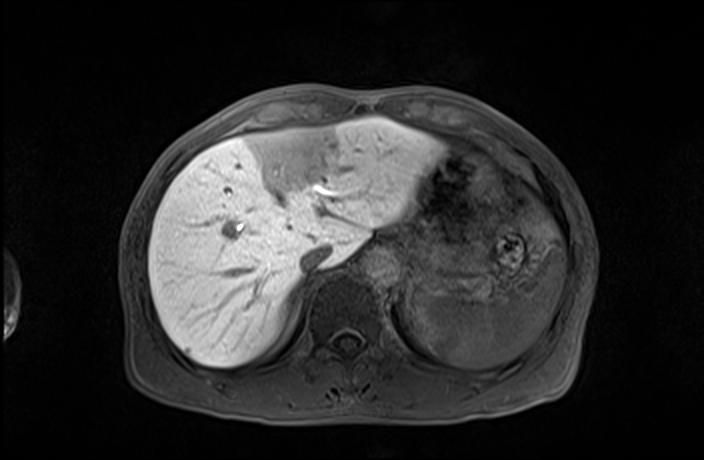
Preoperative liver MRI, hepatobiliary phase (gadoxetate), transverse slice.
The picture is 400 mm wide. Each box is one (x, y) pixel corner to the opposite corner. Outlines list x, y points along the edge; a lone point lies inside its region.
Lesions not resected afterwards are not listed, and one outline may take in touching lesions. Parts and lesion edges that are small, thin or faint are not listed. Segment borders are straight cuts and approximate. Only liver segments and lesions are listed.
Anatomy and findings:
- Segment I (caudate lobe): outline 326,216 335,216 342,222 359,226 366,232 371,232 371,235 341,263 336,263 333,267 318,267 318,264 332,253 332,246 322,245 319,249 310,249 310,236 318,224 326,221
- Segment II (left lateral section, superior): (328, 116) to (445, 231)
- Segment IV (left medial section): outline 300,126 327,126 329,215 313,228 311,235 296,225 238,139 240,134
- Segment VII (right posterior section, superior): outline 286,264 297,264 299,277 281,317 265,347 241,363 212,367 194,361 172,343 156,317 150,288 213,280 226,274
- Segment VIII (right anterior section, superior): outline 232,136 237,136 295,225 309,236 309,251 299,258 299,263 150,287 148,238 168,186 198,152
No resected lesion lies on this slice.